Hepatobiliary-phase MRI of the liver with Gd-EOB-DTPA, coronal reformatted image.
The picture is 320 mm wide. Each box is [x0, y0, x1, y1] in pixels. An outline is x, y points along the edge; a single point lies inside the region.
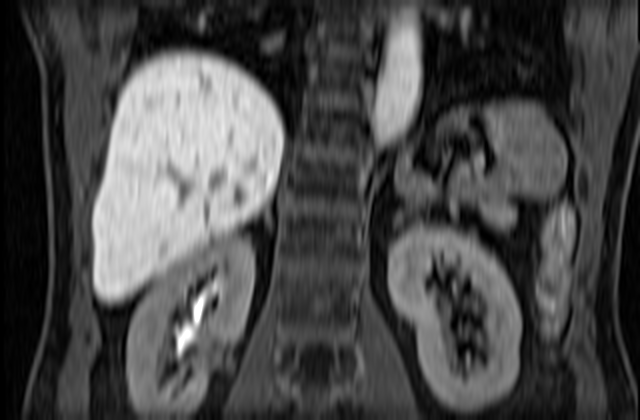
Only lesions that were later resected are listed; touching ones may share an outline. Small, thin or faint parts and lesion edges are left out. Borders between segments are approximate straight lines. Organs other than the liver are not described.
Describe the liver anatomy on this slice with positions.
Couinaud segment VI occupies [92, 146, 285, 307]. Couinaud segment VII is seen at [108, 56, 285, 146].
No lesion that was later resected is cut by this slice.